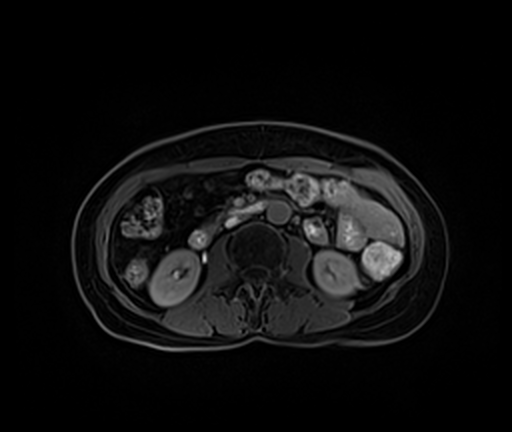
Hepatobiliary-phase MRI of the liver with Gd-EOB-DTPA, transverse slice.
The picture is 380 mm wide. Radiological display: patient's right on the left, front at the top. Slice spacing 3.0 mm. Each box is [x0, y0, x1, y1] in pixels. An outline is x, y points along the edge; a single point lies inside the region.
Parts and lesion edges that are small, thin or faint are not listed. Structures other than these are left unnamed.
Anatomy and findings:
- Right paraspinal musculature: [162, 296, 245, 335]
- Left paraspinal musculature: [266, 296, 351, 333]